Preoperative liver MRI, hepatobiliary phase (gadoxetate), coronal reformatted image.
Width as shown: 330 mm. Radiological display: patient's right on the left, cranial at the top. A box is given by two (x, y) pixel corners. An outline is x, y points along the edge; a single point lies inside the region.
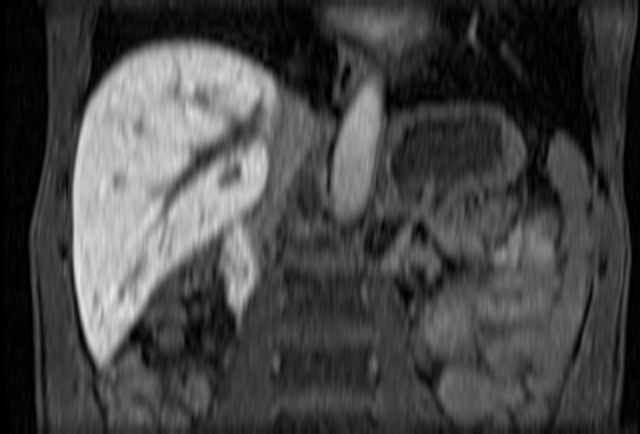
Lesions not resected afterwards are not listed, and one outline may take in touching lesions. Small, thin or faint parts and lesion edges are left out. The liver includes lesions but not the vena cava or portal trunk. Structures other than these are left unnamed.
{"liver": "outline (149, 41) (220, 41) (223, 47) (236, 47) (253, 68) (273, 76) (279, 127) (271, 130) (271, 140) (265, 144) (267, 174) (261, 201) (243, 209) (234, 223) (223, 223) (202, 250) (191, 250) (167, 270) (137, 323) (119, 340) (109, 364) (95, 365) (76, 296) (72, 256) (76, 164) (72, 157) (82, 110) (104, 69)", "spleen": "outline (557, 129) (562, 129) (567, 140) (572, 142) (575, 149) (579, 150) (581, 161) (585, 164) (587, 171) (585, 181) (589, 191) (588, 196) (560, 195) (560, 184) (548, 167) (550, 144) (556, 140)"}
This slice passes through no resected lesion.